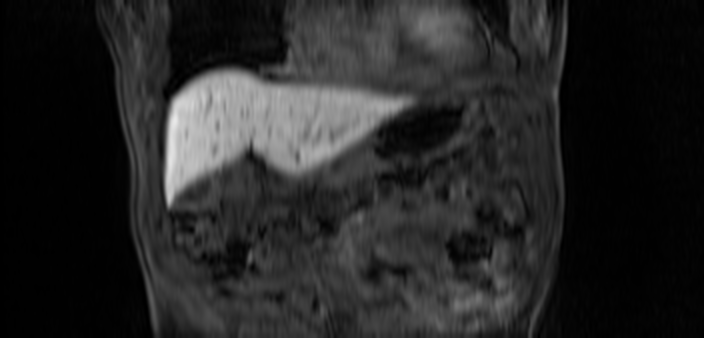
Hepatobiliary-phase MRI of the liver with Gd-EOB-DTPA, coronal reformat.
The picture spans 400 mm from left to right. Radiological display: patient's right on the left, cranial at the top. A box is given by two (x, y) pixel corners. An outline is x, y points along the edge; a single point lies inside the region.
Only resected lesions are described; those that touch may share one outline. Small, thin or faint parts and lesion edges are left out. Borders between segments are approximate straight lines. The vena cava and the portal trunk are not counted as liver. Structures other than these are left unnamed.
Liver: outline (219, 69) (250, 74) (263, 85) (368, 90) (371, 95) (400, 95) (411, 104) (389, 120) (377, 120) (360, 142) (352, 142) (310, 173) (283, 173) (280, 168) (271, 168) (262, 152) (247, 147) (183, 184) (167, 205) (164, 138) (172, 101) (184, 85).
No resected lesion lies on this slice.